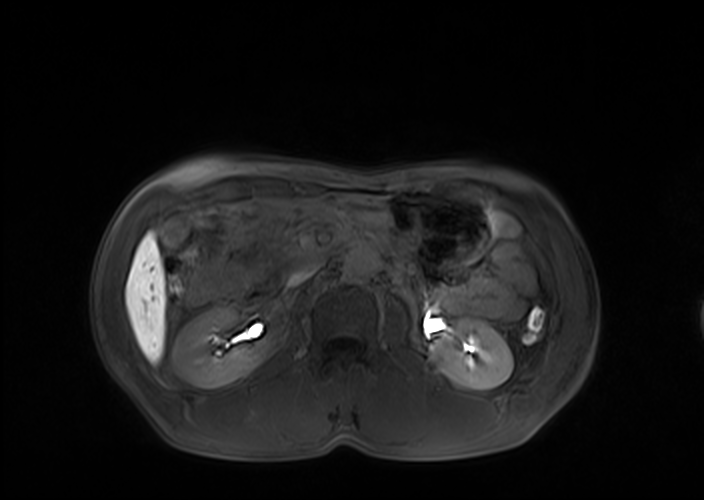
Gd-EOB-DTPA MRI, hepatobiliary phase, before liver resection, transverse slice.
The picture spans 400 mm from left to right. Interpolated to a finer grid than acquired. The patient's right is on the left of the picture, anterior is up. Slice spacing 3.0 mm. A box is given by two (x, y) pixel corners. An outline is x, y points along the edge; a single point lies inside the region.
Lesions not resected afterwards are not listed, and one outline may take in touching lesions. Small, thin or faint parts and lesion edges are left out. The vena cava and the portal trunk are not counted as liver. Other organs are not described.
The liver lies at (124, 232)-(163, 361). The right paraspinal muscle group lies at (296, 409). Left paraspinal muscle group: (350, 364)-(491, 443).